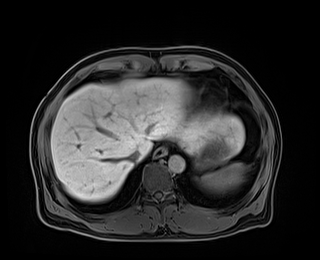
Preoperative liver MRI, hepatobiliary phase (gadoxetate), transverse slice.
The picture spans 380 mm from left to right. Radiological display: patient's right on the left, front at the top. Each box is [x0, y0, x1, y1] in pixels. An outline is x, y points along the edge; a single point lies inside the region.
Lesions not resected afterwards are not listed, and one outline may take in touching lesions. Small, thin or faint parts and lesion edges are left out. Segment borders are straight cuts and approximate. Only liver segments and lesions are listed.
Couinaud segment I is seen at [136, 138, 152, 162]. Couinaud segment II is seen at [147, 77, 245, 155]. Couinaud segment IV occupies outline 133,76 146,77 146,139 141,137 135,144 137,147 136,149 66,100 68,97 84,86 90,84 106,86 121,79. Couinaud segment VII occupies [55, 159, 132, 201]. Couinaud segment VIII: outline 65,100 131,146 136,151 129,155 126,159 122,160 54,164 51,154 51,128 58,110.
No resected lesion lies on this slice.